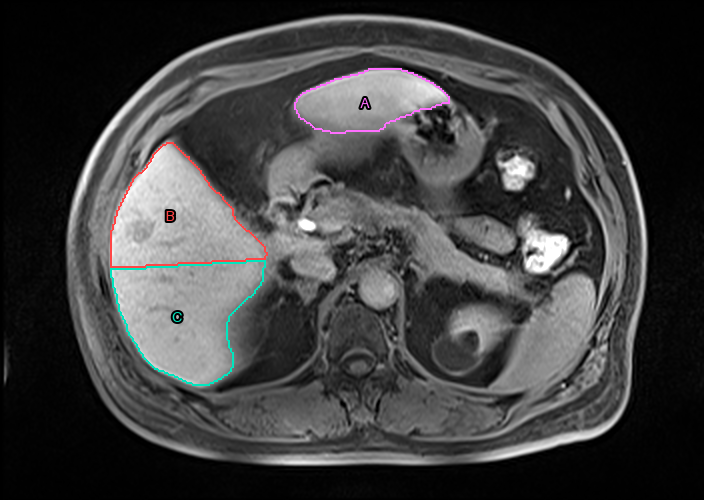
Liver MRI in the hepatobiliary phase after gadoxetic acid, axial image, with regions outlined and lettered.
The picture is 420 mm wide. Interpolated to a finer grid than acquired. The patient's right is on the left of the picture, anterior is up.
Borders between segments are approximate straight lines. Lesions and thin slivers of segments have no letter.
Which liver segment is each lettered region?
A: segment III (left lateral section, inferior)
B: segment V (right anterior section, inferior)
C: segment VI (right posterior section, inferior)